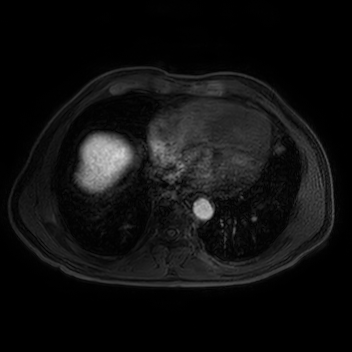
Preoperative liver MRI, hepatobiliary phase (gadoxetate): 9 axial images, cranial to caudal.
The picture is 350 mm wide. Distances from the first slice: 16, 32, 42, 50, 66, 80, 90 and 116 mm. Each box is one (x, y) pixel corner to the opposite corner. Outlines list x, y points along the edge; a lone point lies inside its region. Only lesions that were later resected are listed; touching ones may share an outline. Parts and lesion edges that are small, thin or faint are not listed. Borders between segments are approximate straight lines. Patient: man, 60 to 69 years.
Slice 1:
Seen here: segments IV and VIII.
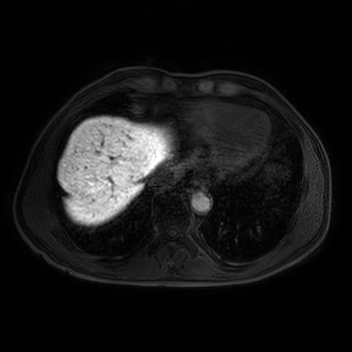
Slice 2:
Seen here: segments II, IV, VII and VIII.
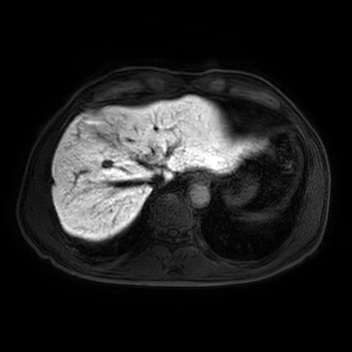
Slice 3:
Seen here: segments I, II, IV, VII and VIII.
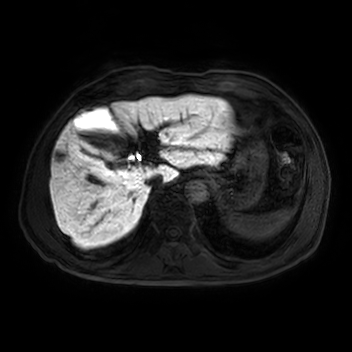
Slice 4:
Seen here: segments I, III, IV, VII and VIII. Lesion at (54, 148) to (65, 162), in segment VIII, longest diameter 15 mm here, hypointense relative to the liver.
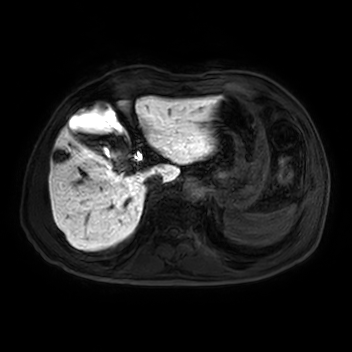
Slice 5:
Seen here: segments I, III, V and VI. Lesion at (51, 147) to (71, 165), located in segment V, longest diameter 21 mm here, darker than the surrounding parenchyma.
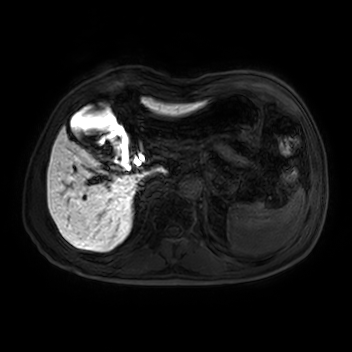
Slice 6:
Seen here: segments III, V and VI.
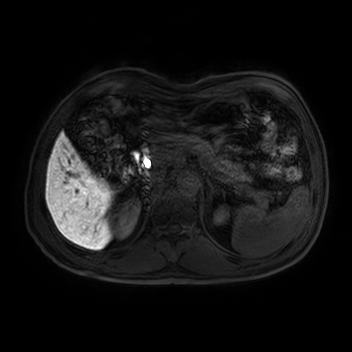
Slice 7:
Seen here: segments V and VI.
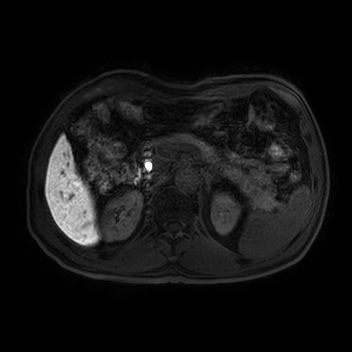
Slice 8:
Seen here: segments V and VI.
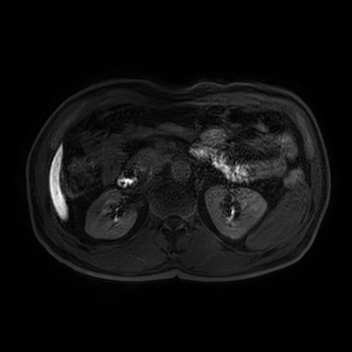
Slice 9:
Seen here: the liver.
Overall: lesion in segment V, up to 21 mm across; later resected. Pathology result on record: hepatocellular carcinoma. Pathology of the surrounding liver: fibrosis or cirrhosis.